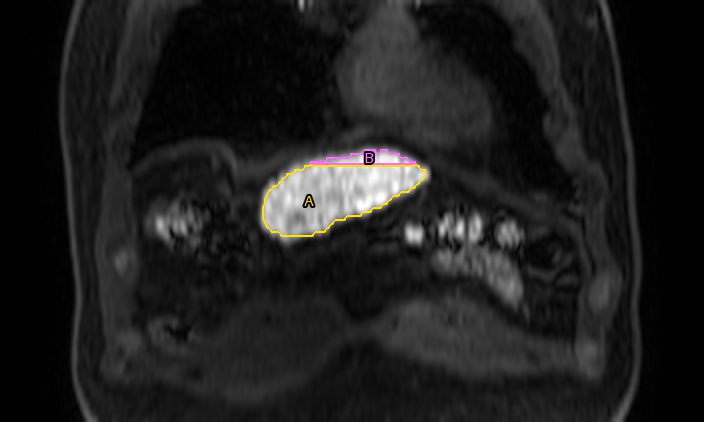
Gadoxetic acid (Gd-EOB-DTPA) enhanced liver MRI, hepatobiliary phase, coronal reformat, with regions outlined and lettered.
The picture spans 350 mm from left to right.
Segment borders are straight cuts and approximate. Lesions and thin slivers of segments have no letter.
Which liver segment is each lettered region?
A: segment 3
B: segment 2